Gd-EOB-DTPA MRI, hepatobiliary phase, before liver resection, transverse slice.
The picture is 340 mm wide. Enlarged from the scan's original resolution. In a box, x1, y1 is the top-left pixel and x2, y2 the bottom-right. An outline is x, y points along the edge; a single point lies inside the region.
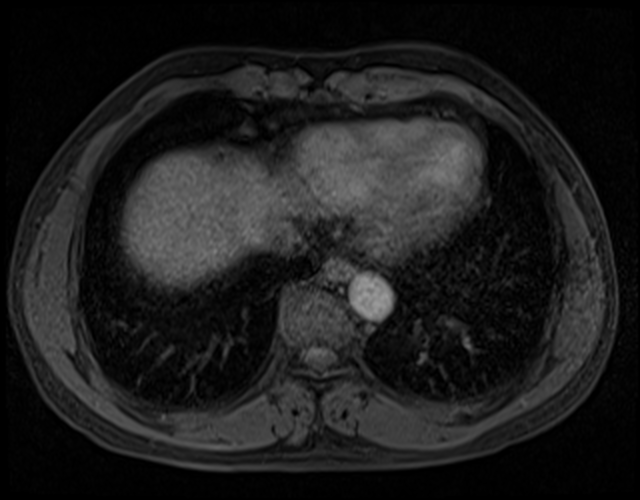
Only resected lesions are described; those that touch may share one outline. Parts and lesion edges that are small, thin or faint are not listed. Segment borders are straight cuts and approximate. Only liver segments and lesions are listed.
Segment 4 occupies outline 178,154 203,158 220,166 247,166 255,170 267,202 263,217 259,221 252,221 166,163 168,158. Segment 7: outline 208,258 225,258 225,263 204,273 201,277 185,283 158,281 140,267 140,262 153,262 154,260 207,260. Segment 8 lies at outline 162,162 247,216 255,226 253,239 229,257 134,259 124,237 128,200 142,176.
No resected lesion lies on this slice.